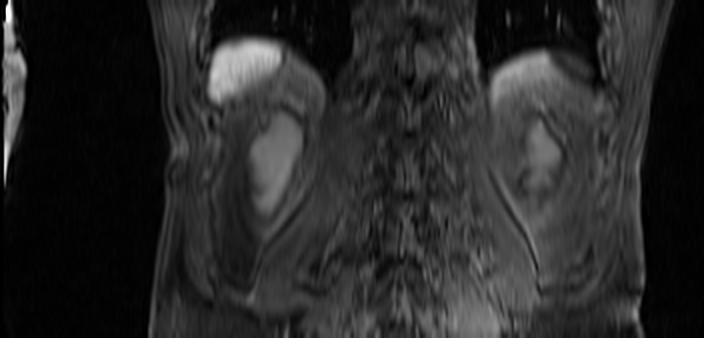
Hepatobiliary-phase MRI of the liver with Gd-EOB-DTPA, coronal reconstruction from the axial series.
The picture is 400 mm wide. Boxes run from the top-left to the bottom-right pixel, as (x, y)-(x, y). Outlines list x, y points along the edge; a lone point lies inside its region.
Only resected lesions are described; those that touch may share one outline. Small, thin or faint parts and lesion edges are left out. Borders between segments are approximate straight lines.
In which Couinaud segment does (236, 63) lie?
Couinaud segment VII.
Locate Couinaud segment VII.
Outline (223, 42) (272, 42) (279, 54) (273, 72) (264, 78) (255, 78) (253, 83) (243, 83) (240, 89) (229, 89) (226, 94) (211, 94) (208, 70) (212, 54).
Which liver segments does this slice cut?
Couinaud segment VII.